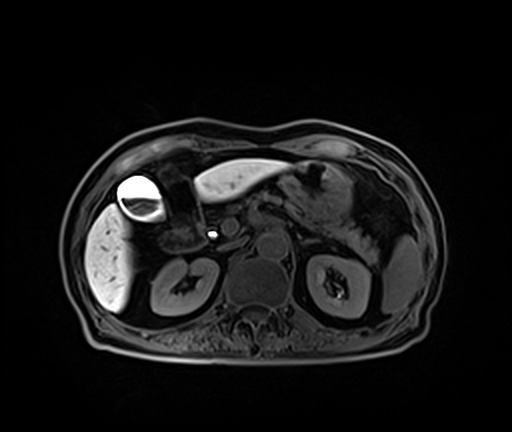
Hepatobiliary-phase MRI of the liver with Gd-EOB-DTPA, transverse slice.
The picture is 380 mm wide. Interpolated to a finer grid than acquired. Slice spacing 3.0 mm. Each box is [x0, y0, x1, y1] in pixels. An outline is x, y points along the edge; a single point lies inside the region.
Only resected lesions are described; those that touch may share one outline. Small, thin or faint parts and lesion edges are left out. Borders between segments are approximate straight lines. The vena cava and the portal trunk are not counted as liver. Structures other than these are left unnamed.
The liver occupies outline 110,204 119,210 127,226 125,247 129,254 131,270 125,301 117,311 104,307 94,295 86,275 84,261 88,234 98,216 and outline 240,158 279,160 285,162 287,167 254,181 249,187 231,197 210,201 198,193 196,178 202,172 222,162. The spleen is seen at outline 406,234 411,236 419,254 419,277 415,289 405,300 405,303 397,309 386,311 384,309 386,272 390,267 390,262 400,240. The right back muscle group (paraspinal) is seen at outline 210,326 219,326 224,336 245,336 249,349 245,353 182,353 150,343 150,338 154,336 181,334 186,330. Left back muscle group (paraspinal): outline 294,328 303,328 308,332 323,332 324,334 357,334 359,339 353,345 336,347 335,349 316,349 315,351 266,351 264,349 264,344 268,340 278,336 287,336.